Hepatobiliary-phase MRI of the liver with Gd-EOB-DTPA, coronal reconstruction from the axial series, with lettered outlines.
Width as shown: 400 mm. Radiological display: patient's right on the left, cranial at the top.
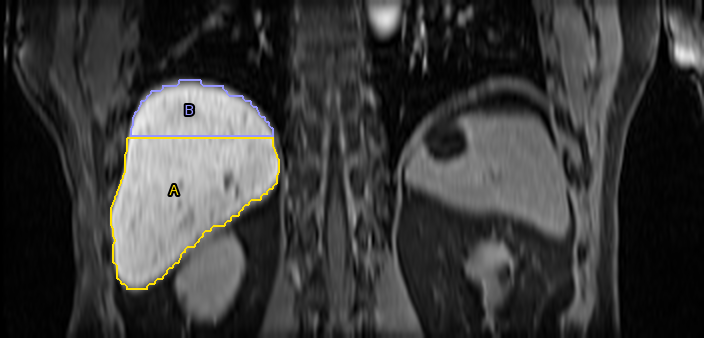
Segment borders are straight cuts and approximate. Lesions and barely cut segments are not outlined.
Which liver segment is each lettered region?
A: segment VI (right posterior section, inferior)
B: segment VII (right posterior section, superior)